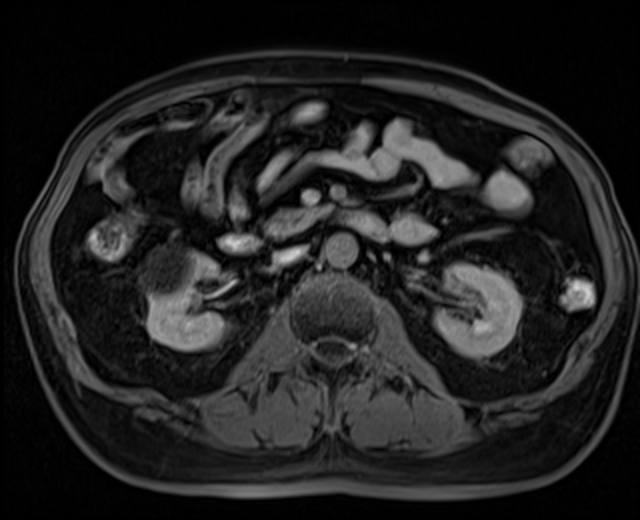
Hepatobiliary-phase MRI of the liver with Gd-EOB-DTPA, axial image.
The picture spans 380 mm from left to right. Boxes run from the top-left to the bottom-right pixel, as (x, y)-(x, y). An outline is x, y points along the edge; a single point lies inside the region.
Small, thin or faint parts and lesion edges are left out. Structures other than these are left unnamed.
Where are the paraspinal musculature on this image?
Right paraspinal musculature: (202, 378)-(325, 445). The left paraspinal musculature lies at (342, 376)-(463, 453).